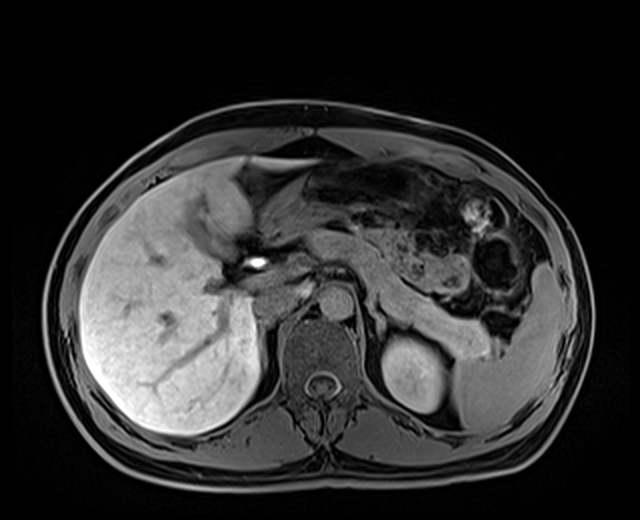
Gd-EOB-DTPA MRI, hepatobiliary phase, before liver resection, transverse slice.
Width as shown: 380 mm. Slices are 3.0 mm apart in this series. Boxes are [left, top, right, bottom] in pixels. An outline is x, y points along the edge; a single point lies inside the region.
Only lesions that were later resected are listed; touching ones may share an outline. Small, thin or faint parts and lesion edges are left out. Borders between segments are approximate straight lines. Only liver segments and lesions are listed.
Segment 3 lies at outline 258,156 262,158 309,160 309,163 296,165 295,167 286,167 285,169 268,169 267,167 260,167 252,161 252,158 257,158. Segment 4 occupies outline 226,158 241,158 233,181 247,204 247,223 237,231 220,227 210,217 205,201 200,201 180,223 140,197 186,170. Segment 5: outline 138,198 183,224 195,247 217,262 221,270 219,285 228,292 247,296 251,300 251,309 80,333 80,294 90,262 106,232. Segment 6 is seen at outline 244,310 251,310 255,322 259,362 257,383 247,401 227,421 199,433 166,433 136,423 114,403 94,377 84,357 82,334 88,332.